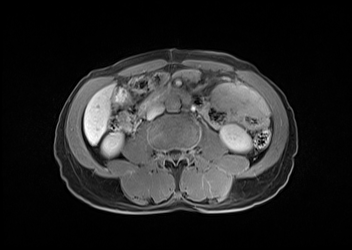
Gadoxetic acid (Gd-EOB-DTPA) enhanced liver MRI, hepatobiliary phase, axial slice.
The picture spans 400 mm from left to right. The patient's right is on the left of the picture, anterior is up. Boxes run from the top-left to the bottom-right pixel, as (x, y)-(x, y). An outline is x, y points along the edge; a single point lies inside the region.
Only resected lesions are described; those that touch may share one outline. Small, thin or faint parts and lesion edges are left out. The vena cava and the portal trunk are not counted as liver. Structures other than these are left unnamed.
The liver is seen at (84, 84)-(115, 145). The right back muscle group (paraspinal) is seen at (122, 167)-(173, 202). The left back muscle group (paraspinal) is seen at (179, 166)-(230, 199).
No lesion that was later resected is cut by this slice.